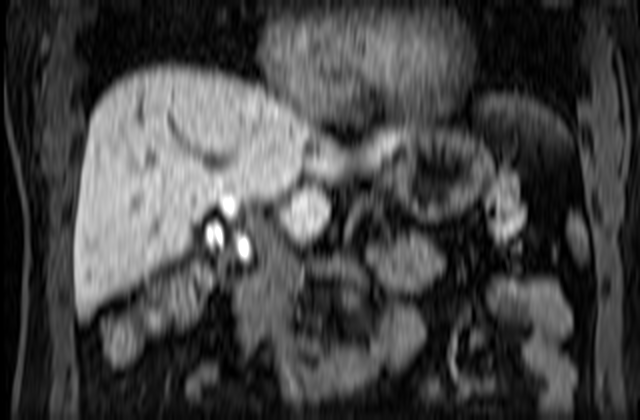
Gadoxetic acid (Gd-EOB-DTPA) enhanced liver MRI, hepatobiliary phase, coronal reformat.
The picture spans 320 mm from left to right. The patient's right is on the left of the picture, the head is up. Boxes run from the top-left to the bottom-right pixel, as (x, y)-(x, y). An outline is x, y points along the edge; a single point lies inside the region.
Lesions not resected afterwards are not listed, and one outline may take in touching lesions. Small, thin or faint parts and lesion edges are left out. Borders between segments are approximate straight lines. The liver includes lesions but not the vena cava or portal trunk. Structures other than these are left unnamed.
The liver is seen at outline (169, 63) (173, 70) (208, 70) (211, 77) (262, 91) (307, 127) (307, 147) (332, 147) (343, 155) (345, 166) (335, 180) (319, 183) (329, 204) (327, 222) (316, 237) (291, 237) (270, 195) (211, 202) (189, 225) (178, 258) (163, 258) (81, 314) (74, 292) (74, 232) (92, 113) (123, 77) (166, 70) and point (385, 141). The spleen lies at outline (575, 217) (579, 218) (579, 222) (583, 225) (583, 229) (587, 232) (585, 243) (581, 246) (581, 257) (580, 258) (576, 257) (578, 246) (572, 243) (572, 239) (570, 236) (570, 232) (572, 229) (572, 225).
This slice passes through no resected lesion.